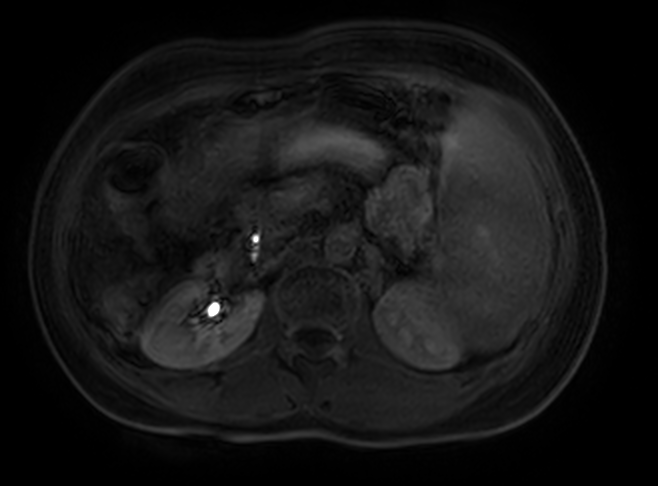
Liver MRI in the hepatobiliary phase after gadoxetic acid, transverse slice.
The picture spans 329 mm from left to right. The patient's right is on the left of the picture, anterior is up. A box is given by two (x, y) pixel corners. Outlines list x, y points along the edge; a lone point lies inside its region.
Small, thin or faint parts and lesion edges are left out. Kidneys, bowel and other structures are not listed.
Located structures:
- Spleen: outline (468, 106) (491, 112) (521, 140) (539, 168) (549, 212) (549, 273) (531, 309) (509, 339) (495, 349) (472, 345) (442, 309) (442, 286) (456, 283) (456, 262) (442, 227) (438, 170) (450, 126) (458, 112)